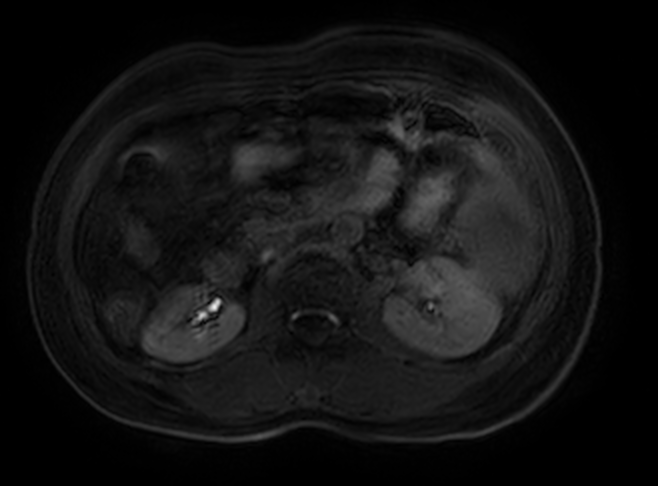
Gadoxetic acid (Gd-EOB-DTPA) enhanced liver MRI, hepatobiliary phase, transverse slice.
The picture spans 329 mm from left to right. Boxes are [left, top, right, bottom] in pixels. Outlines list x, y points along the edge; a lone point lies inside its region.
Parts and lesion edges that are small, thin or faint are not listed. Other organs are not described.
Findings:
- Spleen: [462, 178, 535, 293]